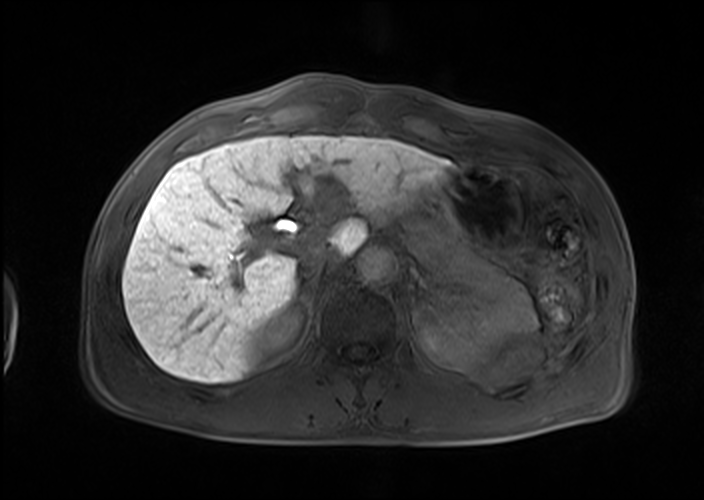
Hepatobiliary-phase MRI of the liver with Gd-EOB-DTPA, transverse slice.
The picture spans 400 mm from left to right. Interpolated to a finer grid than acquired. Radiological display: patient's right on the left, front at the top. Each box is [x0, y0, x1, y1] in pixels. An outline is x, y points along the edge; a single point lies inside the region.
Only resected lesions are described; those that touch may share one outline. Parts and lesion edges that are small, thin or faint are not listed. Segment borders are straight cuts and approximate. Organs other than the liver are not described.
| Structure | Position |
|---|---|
| Couinaud segment I | outline 342,214 340,220 344,218 361,218 367,226 367,239 351,255 342,255 329,241 326,241 326,238 330,235 330,228 340,221 339,219 332,220 |
| Couinaud segment III | outline 296,132 393,138 440,158 449,158 455,169 385,223 370,221 351,209 346,209 329,223 318,223 312,217 298,169 |
| Couinaud segment IV | outline 258,136 293,138 297,156 295,201 281,215 265,219 258,219 220,189 190,159 210,146 |
| Couinaud segment VII | outline 128,250 293,290 293,301 257,332 253,348 255,371 229,383 204,383 182,379 160,369 160,364 136,339 126,313 122,268 |
| Couinaud segment VIII | outline 186,156 210,182 257,218 247,226 247,231 262,250 279,252 297,262 299,283 295,289 126,249 148,198 166,172 |
| focal liver lesion | outline 318,172 339,174 341,181 351,192 351,203 345,213 329,223 318,223 312,217 312,178; lying in Couinaud segment III; longest diameter 31 mm here; hypointense relative to the liver |